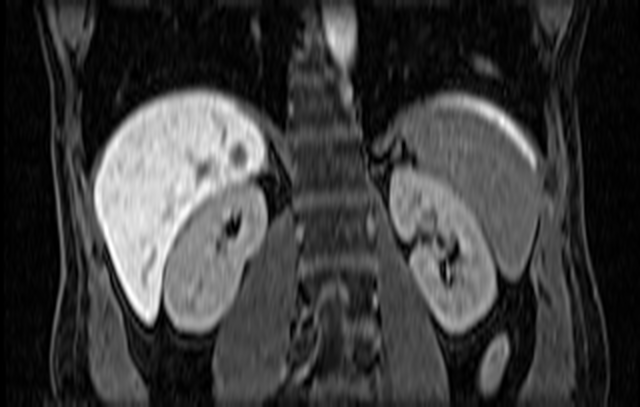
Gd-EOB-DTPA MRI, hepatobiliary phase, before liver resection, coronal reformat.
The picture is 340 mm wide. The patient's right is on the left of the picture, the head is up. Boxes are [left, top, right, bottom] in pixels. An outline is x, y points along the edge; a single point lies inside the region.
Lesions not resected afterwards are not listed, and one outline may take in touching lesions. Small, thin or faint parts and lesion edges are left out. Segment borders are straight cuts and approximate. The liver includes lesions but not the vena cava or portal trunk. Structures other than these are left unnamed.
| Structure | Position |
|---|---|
| liver | outline 173,90 216,90 219,96 226,96 241,113 247,114 259,131 263,156 254,174 249,174 238,186 224,186 222,191 203,197 181,221 163,261 155,315 145,321 120,281 98,219 94,193 106,148 120,125 139,107 156,102 159,96 170,96 and outline 441,96 478,96 481,102 490,102 493,107 498,107 501,113 506,113 507,117 513,120 515,128 521,131 523,145 520,140 514,139 508,129 501,129 500,125 489,118 486,112 475,112 472,106 449,106 446,101 440,100 |
| spleen | outline 435,107 472,107 483,119 492,119 495,128 504,130 529,159 537,202 527,258 516,282 507,282 502,275 476,204 448,174 425,169 420,154 402,139 400,131 407,119 420,119 |
| lesion | outline 233,141 242,141 243,142 245,151 249,159 247,168 244,174 239,174 236,169 230,168 230,165 228,162 228,154; in segment VII, partly also segment VI; 19 mm across on this slice; hypointense relative to the liver |